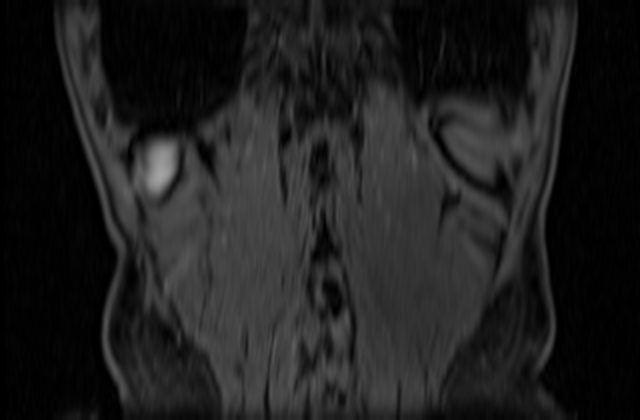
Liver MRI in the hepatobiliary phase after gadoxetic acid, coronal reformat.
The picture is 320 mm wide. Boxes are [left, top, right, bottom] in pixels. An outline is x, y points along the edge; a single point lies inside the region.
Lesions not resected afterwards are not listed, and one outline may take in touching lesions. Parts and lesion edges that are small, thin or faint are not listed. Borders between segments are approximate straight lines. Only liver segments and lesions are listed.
Findings:
- Segment 6: outline 155,147 174,147 175,148 175,152 171,155 171,173 169,176 169,180 165,183 165,187 162,195 151,195 150,194 148,169 152,166 150,155 154,152
No resected lesion lies on this slice.